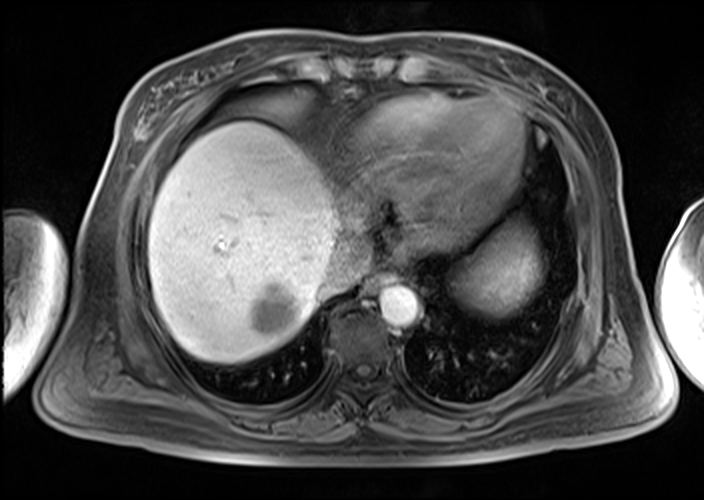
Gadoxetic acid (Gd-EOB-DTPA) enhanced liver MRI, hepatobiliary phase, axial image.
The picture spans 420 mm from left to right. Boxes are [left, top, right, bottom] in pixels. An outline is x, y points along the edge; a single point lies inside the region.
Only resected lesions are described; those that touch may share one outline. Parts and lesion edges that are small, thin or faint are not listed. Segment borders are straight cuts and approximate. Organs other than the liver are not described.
Couinaud segment IV occupies outline 246,118 269,124 309,156 317,181 327,196 329,243 325,251 310,247 267,219 256,217 174,169 196,138 230,120. Couinaud segment VII: outline 290,292 313,292 311,307 299,327 283,339 239,359 208,359 182,345 174,337 162,309. Couinaud segment VIII is seen at outline 172,170 223,196 256,218 267,220 310,248 323,252 315,293 290,291 160,307 150,269 150,228 158,190. The liver lesion is seen at [248, 284, 297, 337], in Couinaud segment VII, 34 mm across on this slice, hypointense relative to the liver.